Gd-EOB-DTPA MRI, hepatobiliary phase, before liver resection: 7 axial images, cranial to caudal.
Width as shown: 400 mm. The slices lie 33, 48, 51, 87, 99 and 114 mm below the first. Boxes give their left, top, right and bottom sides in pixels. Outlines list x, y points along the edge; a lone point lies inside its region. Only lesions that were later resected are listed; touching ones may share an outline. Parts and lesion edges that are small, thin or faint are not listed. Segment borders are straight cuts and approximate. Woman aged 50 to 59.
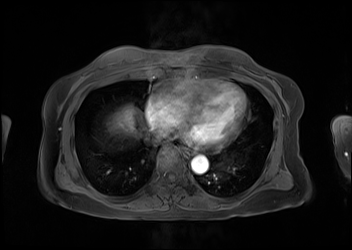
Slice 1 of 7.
Cuts Couinaud segments IV and VIII.
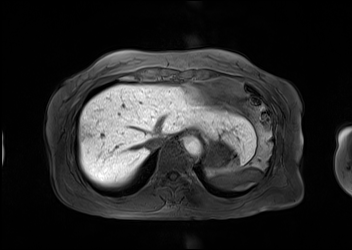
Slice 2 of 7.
Cuts Couinaud segments II, IV, VII and VIII.
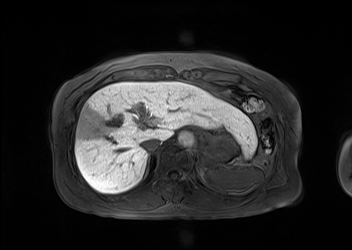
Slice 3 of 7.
Cuts Couinaud segments I, II, IV, VII and VIII. Focal liver lesion at left=104, top=112, right=124, bottom=127, in Couinaud segment VIII with extension into Couinaud segment IV, longest diameter 26 mm here, darker than the surrounding parenchyma.
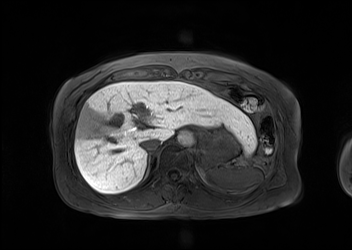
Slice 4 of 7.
Cuts Couinaud segments I, II, IV, VII and VIII. Focal liver lesion at left=105, top=112, right=124, bottom=128, located in Couinaud segment VIII with extension into Couinaud segment IV, longest diameter 26 mm here, darker than the surrounding parenchyma.
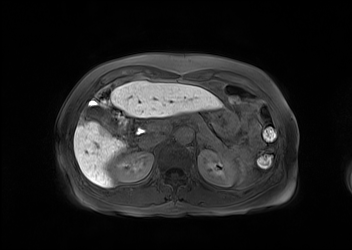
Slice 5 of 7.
Cuts Couinaud segments III, V and VI.
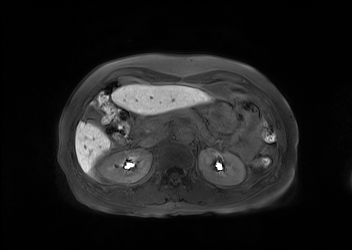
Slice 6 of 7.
Cuts Couinaud segments III, V and VI.
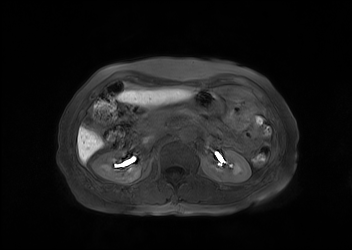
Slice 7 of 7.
Cuts the liver.
Summary: focal liver lesion in Couinaud segments IV and VIII, up to 26 mm across; later resected. Pathology result on record: hepatocellular carcinoma with intrahepatic cholangiocarcinoma. Non-tumoral liver on pathology: fibrosis or cirrhosis.